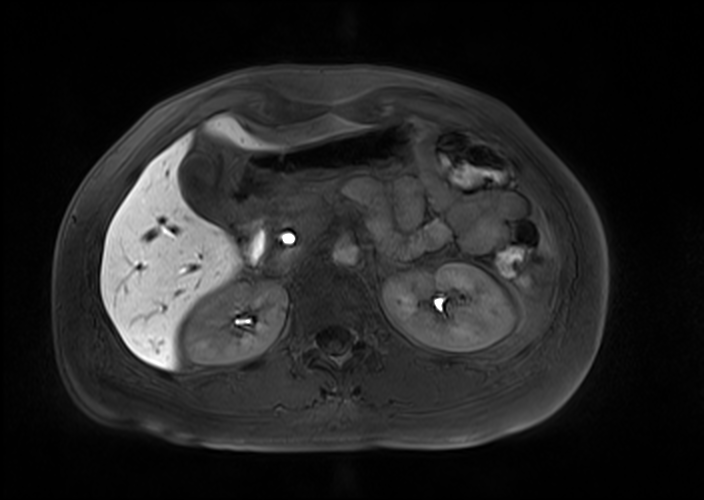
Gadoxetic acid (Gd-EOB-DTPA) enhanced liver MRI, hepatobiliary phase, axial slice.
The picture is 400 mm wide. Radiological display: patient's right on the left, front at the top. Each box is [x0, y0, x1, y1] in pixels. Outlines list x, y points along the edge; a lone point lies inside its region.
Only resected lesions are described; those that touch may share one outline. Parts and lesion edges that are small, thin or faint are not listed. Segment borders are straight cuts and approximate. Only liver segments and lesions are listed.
Segment 3 lies at (224, 127). Segment 5 lies at (158, 250). Segment 6: (149, 333).
No lesion that was later resected is cut by this slice.